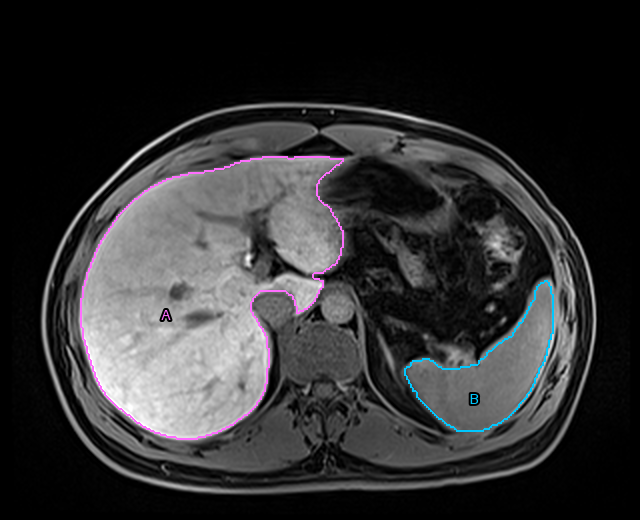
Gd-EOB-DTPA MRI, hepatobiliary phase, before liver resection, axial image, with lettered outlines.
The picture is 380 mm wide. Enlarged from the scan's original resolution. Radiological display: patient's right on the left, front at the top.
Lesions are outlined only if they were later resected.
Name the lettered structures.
A: liver
B: spleen